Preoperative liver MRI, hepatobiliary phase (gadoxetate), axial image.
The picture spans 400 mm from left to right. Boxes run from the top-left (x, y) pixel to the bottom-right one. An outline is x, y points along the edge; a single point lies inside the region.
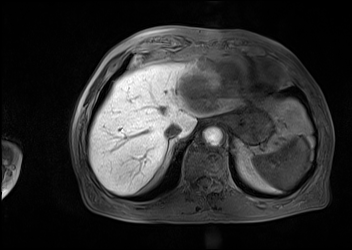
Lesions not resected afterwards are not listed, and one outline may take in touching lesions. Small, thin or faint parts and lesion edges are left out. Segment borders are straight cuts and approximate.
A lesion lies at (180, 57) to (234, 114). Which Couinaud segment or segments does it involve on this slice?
S2.
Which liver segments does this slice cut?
S1, S2, S4, S7 and S8.
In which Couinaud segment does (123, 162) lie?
S7.
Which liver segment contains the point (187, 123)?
S1.